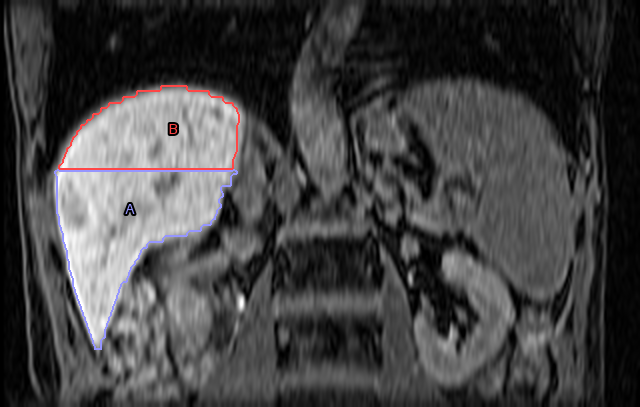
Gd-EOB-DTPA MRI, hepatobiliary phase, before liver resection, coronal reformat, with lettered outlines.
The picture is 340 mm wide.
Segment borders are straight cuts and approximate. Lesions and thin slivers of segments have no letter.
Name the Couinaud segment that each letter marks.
A: segment 6
B: segment 7